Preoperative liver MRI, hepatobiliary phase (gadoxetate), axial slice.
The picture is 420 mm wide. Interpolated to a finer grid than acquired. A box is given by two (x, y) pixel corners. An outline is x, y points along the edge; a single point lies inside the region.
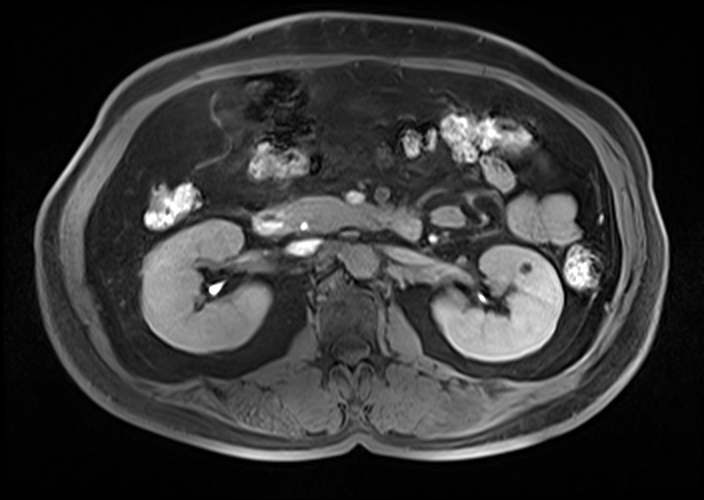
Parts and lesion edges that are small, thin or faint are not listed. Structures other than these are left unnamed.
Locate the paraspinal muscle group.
The right paraspinal muscle group is seen at outline (312, 370) (321, 374) (322, 384) (335, 380) (347, 388) (345, 401) (337, 406) (339, 425) (333, 431) (324, 429) (304, 431) (299, 435) (268, 435) (238, 423) (226, 411) (228, 400) (242, 388) (267, 390) (290, 376). The left paraspinal muscle group is seen at outline (392, 366) (407, 368) (422, 378) (439, 382) (444, 388) (453, 384) (460, 388) (473, 386) (483, 390) (493, 398) (489, 421) (465, 433) (439, 437) (378, 429) (370, 417) (372, 408) (362, 397) (362, 382) (366, 378) (383, 380).